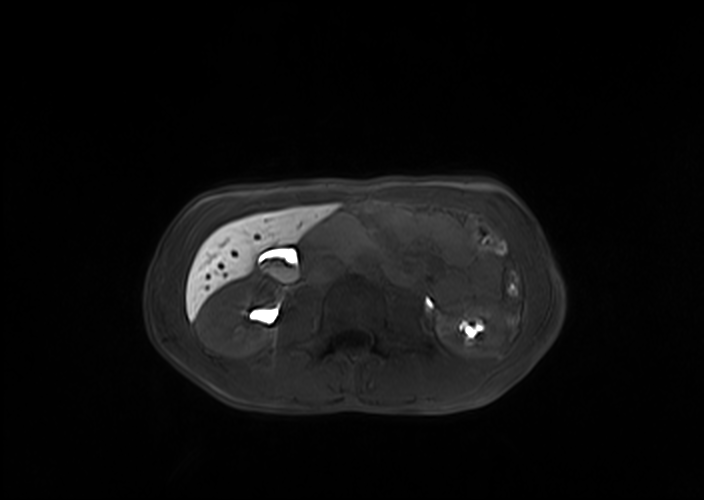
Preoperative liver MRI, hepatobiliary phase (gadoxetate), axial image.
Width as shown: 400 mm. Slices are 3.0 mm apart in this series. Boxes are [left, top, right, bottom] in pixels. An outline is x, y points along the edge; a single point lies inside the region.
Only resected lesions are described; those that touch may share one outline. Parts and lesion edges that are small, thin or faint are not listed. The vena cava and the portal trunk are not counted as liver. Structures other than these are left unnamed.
The liver lies at outline 326,202 337,202 339,207 312,225 297,245 276,243 271,249 262,251 255,260 253,271 222,283 203,302 193,321 186,315 188,274 202,244 214,232 242,218. The right paraspinal muscle group lies at (289, 376). The left paraspinal muscle group is seen at (427, 377).
This slice passes through no resected lesion.